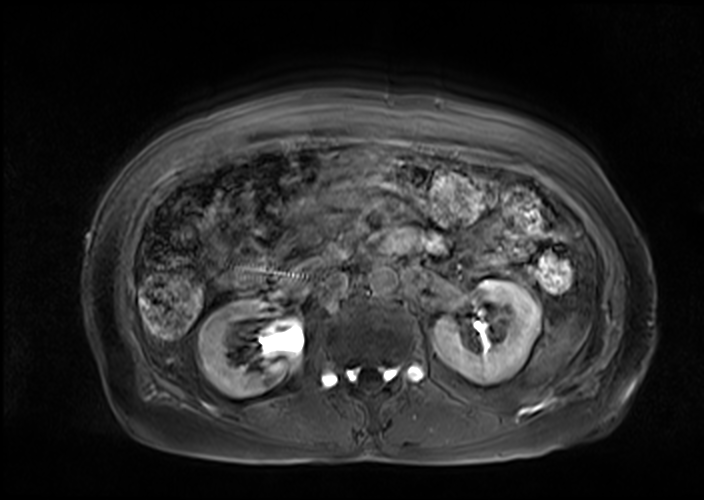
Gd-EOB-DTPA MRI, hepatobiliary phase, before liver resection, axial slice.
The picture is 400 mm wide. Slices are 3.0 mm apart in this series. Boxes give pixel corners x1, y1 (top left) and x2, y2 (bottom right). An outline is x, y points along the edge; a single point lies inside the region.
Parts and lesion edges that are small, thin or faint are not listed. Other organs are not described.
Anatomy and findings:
- Spleen: x1=536 y1=334 x2=567 y2=375
- Right paraspinal muscle group: x1=242 y1=394 x2=363 y2=445
- Left paraspinal muscle group: (428, 421)